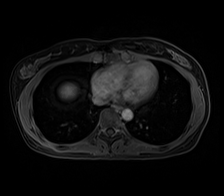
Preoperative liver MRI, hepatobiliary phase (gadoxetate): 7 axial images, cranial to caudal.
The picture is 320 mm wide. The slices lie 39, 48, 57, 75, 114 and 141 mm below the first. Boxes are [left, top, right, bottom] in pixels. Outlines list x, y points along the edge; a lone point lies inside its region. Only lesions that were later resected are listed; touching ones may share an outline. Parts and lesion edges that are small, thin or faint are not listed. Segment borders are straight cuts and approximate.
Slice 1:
Shows segment VIII.
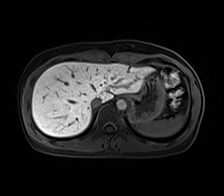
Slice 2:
Shows segments I, II, IV, VII and VIII.
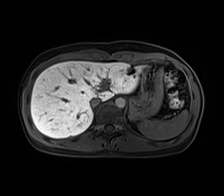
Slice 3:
Shows segments I, II, IV, VII and VIII.
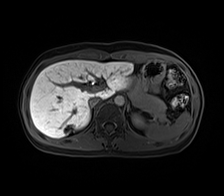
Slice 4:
Shows segments I, III, IV, V and VI. Hepatic lesion at [63, 124, 75, 134], lying in segment VI, longest diameter 22 mm here, darker than the surrounding parenchyma.
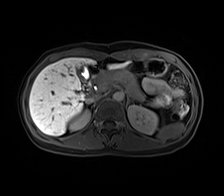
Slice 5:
Shows segments III, IV, V and VI.
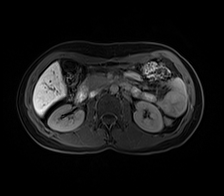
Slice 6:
Shows the liver.
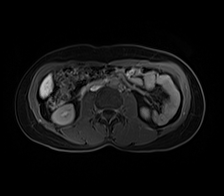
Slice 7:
Shows the liver.
Overall: hepatic lesion in segment VI with extension into segment VII, up to 22 mm across; later resected.